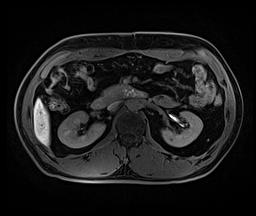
Preoperative liver MRI, hepatobiliary phase (gadoxetate), transverse slice.
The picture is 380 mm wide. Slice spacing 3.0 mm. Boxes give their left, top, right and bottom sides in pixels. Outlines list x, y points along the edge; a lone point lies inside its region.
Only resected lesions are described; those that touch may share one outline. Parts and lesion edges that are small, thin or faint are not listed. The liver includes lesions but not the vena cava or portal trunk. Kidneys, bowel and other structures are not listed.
The liver lies at outline (38, 99) (40, 100) (42, 106) (45, 112) (47, 114) (47, 120) (48, 121) (48, 144) (47, 145) (40, 141) (35, 133) (34, 108) (35, 107) (36, 101). The right paraspinal muscle group occupies outline (110, 143) (113, 143) (116, 147) (125, 148) (125, 155) (122, 159) (112, 149) (112, 154) (118, 159) (119, 166) (110, 172) (81, 174) (69, 170) (63, 165) (67, 159) (81, 159) (86, 163) (90, 160) (88, 158) (90, 153). The left paraspinal muscle group is seen at outline (143, 141) (163, 155) (165, 160) (181, 159) (189, 162) (189, 169) (167, 177) (153, 176) (151, 173) (142, 175) (135, 171) (131, 166) (130, 153) (133, 149) (139, 149).
This slice passes through no resected lesion.